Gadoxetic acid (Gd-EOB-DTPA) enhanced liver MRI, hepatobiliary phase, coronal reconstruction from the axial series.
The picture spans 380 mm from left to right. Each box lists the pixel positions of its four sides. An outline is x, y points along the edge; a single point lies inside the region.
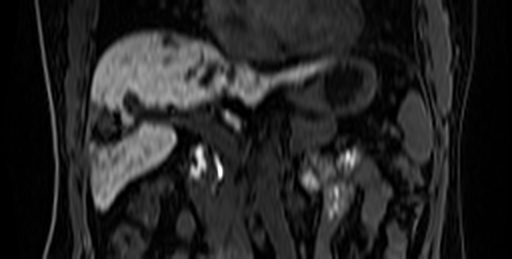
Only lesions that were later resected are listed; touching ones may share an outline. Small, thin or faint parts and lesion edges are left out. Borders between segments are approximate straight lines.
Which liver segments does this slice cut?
Couinaud segments I, II, IV, V and VIII.
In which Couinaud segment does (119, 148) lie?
Couinaud segment V.
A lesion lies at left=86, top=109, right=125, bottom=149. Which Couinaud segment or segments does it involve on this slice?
Couinaud segment V.
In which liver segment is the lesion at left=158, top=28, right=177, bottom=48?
Couinaud segment VIII.
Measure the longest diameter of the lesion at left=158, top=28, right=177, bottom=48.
About 18 mm.